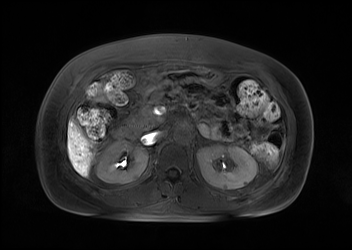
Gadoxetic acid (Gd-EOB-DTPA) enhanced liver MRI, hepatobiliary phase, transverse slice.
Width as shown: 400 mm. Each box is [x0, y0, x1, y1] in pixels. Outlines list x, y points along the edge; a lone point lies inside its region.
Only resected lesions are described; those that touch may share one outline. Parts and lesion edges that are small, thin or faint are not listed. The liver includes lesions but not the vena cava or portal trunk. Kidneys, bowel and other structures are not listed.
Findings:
- Liver: outline 69,120 77,127 89,145 92,158 88,178 80,175 70,162 67,150
- Right back muscle group (paraspinal): (148, 193)
- Left back muscle group (paraspinal): (195, 197)
No lesion that was later resected is cut by this slice.